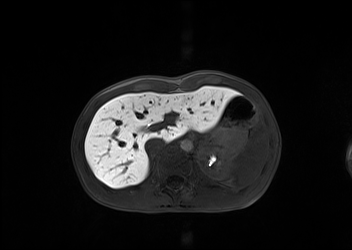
Preoperative liver MRI, hepatobiliary phase (gadoxetate), axial image.
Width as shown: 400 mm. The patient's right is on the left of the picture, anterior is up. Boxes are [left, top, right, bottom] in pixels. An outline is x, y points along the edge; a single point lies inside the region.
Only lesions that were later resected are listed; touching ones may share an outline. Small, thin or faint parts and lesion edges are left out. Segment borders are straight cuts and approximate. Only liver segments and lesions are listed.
Segment I (caudate lobe): (170, 133). Segment II (left lateral section, superior) lies at (200, 110). Segment IV (left medial section) lies at (160, 109). Segment VII (right posterior section, superior) lies at (117, 165). Segment VIII (right anterior section, superior) lies at (121, 120).